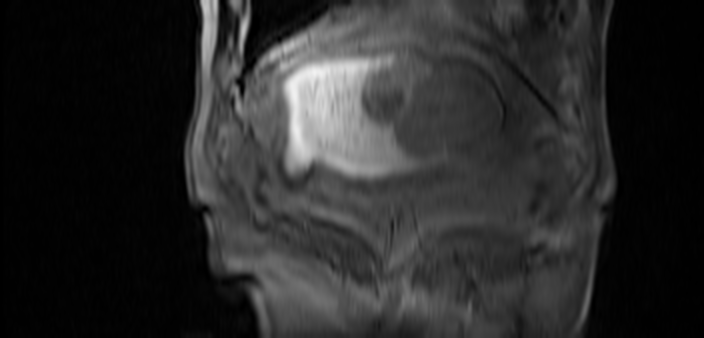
Hepatobiliary-phase MRI of the liver with Gd-EOB-DTPA, coronal reconstruction from the axial series.
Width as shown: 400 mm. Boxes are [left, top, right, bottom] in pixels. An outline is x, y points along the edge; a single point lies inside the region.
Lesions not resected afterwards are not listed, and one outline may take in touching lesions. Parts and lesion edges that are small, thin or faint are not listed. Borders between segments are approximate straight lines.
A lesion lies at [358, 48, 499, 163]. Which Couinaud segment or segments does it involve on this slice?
Segment II with extension into segment III.
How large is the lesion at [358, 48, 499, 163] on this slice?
About 82 mm.
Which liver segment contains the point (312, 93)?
Segment IV.
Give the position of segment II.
Outline 408,48 427,48 426,52 417,52 415,56 432,58 435,63 472,63 501,96 503,115 336,115 340,58 374,58 377,53 406,53.
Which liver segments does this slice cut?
Segments II, III and IV.
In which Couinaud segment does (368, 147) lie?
Segment III.
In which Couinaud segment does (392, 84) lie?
Segment II.
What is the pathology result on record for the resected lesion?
Hepatocellular carcinoma.